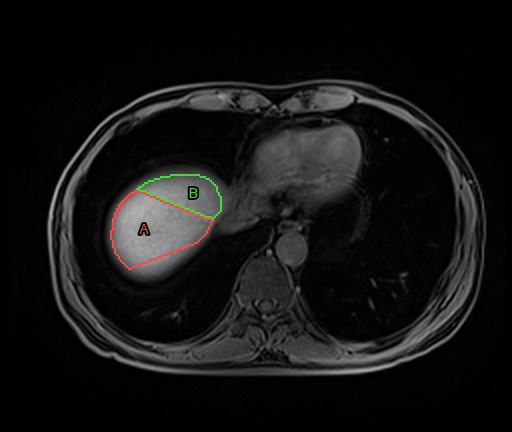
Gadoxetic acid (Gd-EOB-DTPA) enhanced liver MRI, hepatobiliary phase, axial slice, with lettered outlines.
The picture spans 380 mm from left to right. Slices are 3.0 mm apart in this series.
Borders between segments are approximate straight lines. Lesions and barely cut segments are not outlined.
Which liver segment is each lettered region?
A: S8
B: S4